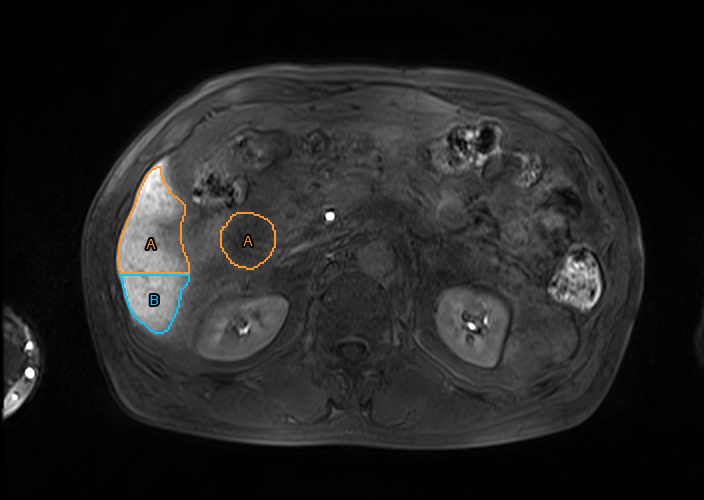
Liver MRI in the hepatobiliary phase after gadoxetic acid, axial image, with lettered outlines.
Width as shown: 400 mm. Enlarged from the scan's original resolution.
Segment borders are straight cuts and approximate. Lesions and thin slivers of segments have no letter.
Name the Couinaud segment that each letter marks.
A: Couinaud segment V
B: Couinaud segment VI